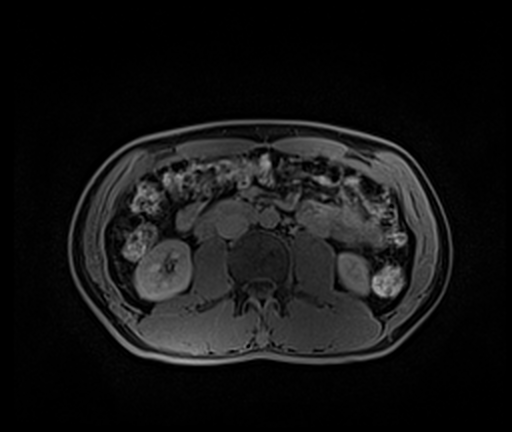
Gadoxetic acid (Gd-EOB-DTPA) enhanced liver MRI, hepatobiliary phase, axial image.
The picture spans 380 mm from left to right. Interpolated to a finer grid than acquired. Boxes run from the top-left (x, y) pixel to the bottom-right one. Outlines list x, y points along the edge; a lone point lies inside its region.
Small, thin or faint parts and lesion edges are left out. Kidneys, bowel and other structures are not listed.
The right paraspinal muscle group occupies outline 222,304 233,304 233,315 238,318 248,312 255,312 259,318 259,325 251,332 251,341 245,344 243,351 188,351 162,347 140,329 142,318 148,316 199,316 212,308 219,308. Left paraspinal muscle group: outline 292,302 305,302 314,310 325,310 334,316 375,318 379,322 379,331 369,343 357,349 342,351 337,347 326,347 284,351 281,345 272,343 268,316 272,310 287,316.